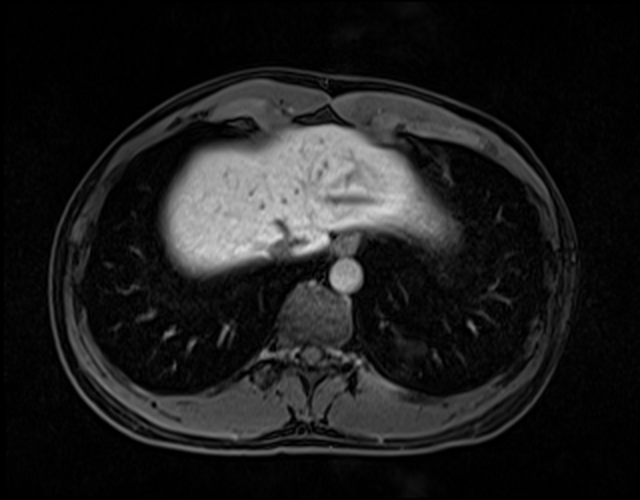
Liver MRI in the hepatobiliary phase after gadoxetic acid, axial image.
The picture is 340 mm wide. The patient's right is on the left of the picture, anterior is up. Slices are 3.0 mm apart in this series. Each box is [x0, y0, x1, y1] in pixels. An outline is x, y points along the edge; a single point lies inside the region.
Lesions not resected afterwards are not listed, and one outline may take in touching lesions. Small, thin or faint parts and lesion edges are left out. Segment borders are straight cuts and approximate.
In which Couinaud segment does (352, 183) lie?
Segment II (left lateral section, superior).
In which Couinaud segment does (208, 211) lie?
Segment VIII (right anterior section, superior).
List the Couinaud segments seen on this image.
Segments I, II, IV, VII and VIII.
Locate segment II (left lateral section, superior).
Outline 330,124 353,130 372,146 399,156 431,208 435,223 427,229 405,225 348,225 324,231 310,227 310,128.